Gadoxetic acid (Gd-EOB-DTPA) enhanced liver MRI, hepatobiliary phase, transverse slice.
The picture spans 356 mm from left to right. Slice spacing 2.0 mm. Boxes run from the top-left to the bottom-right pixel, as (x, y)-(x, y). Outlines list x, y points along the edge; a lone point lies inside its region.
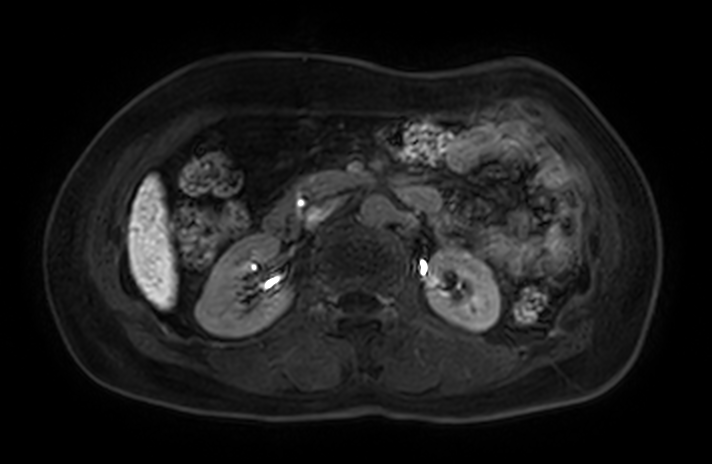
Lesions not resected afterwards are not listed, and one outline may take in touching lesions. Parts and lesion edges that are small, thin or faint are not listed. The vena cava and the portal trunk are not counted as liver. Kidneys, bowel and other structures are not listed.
Located structures:
- Liver: (130, 178)-(173, 305)
- Right paraspinal musculature: (216, 330)-(357, 391)
- Left paraspinal musculature: (376, 330)-(519, 395)
No resected lesion lies on this slice.